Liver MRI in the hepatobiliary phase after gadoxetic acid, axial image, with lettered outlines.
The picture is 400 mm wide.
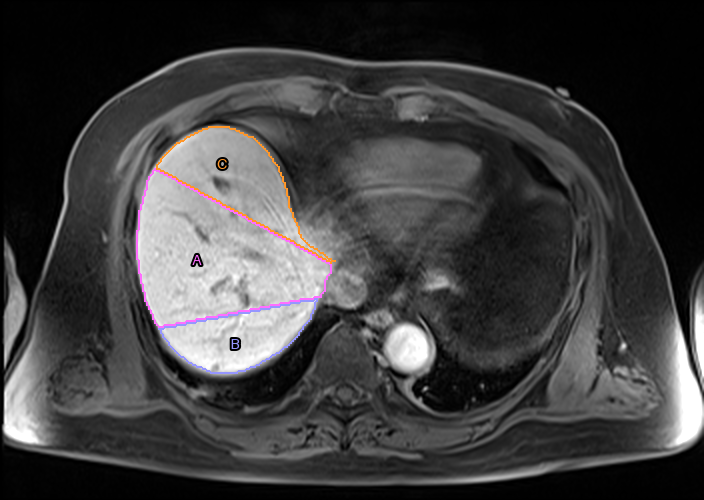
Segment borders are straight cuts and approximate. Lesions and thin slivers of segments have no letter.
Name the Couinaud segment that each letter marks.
A: segment VIII (right anterior section, superior)
B: segment VII (right posterior section, superior)
C: segment IV (left medial section)